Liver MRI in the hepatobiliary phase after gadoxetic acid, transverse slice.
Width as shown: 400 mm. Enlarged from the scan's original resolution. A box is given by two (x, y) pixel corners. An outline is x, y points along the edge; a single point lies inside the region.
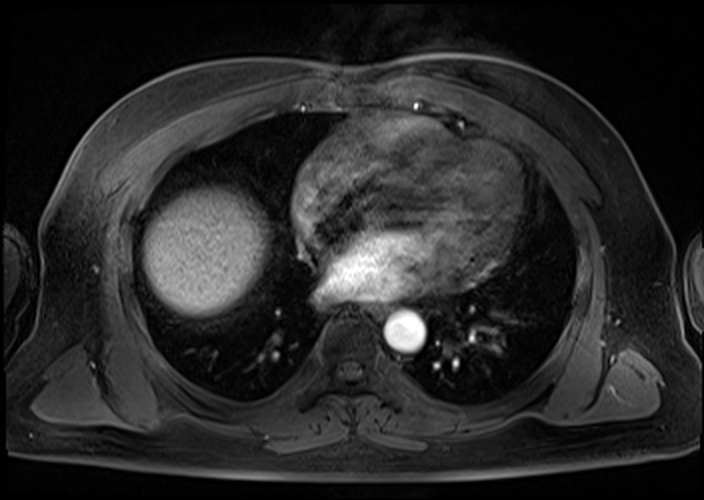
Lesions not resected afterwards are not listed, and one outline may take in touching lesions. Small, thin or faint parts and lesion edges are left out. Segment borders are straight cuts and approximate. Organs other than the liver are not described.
Segment VII is seen at outline (238, 282) (239, 285) (231, 294) (231, 297) (217, 307) (208, 307) (207, 309) (188, 307) (174, 297) (199, 292) (200, 290) (219, 288) (228, 284) (237, 284). Segment VIII: outline (200, 198) (225, 200) (249, 218) (253, 224) (253, 265) (241, 283) (172, 295) (152, 267) (152, 238) (166, 214) (184, 202).